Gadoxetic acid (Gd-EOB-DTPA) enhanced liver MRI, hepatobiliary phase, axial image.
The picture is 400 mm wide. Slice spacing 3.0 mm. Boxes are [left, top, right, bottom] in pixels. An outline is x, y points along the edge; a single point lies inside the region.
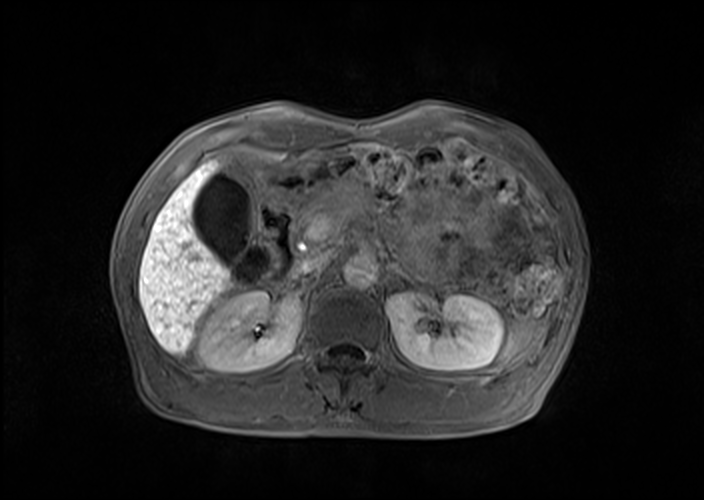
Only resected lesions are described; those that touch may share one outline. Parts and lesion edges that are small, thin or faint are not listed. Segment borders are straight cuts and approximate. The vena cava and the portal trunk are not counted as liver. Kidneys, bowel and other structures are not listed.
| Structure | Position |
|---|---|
| liver | outline 208,160 215,160 221,169 197,188 191,202 191,227 195,237 227,275 221,289 193,322 193,337 185,351 174,355 160,345 148,325 140,301 140,266 158,214 194,170 |
| right back muscle group (paraspinal) | (290, 398) |
| left back muscle group (paraspinal) | outline 392,378 416,384 501,386 505,403 499,409 473,419 382,421 362,415 362,406 352,403 348,397 356,380 371,380 375,391 383,392 |
No resected lesion lies on this slice.